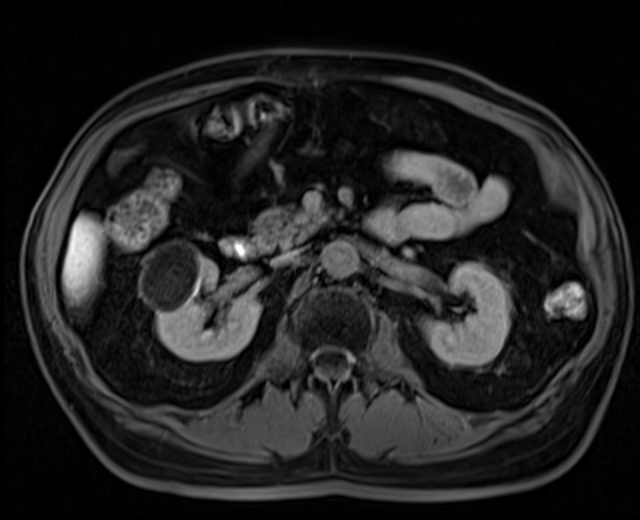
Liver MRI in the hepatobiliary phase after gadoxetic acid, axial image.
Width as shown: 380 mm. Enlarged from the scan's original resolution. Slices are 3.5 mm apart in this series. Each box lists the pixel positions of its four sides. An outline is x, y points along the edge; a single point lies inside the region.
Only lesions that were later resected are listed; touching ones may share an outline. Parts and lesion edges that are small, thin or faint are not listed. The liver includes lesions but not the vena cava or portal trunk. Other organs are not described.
{"liver": "outline (82, 212) (89, 212) (97, 222) (101, 236) (101, 267) (95, 285) (87, 294) (89, 297) (81, 303) (70, 303) (62, 289) (62, 262) (74, 222)", "right paraspinal musculature": "outline (270, 386) (282, 392) (289, 390) (292, 406) (312, 390) (323, 398) (323, 419) (307, 451) (230, 453) (212, 449) (192, 435) (194, 420) (232, 406) (233, 419) (241, 422) (246, 408) (257, 406)", "left paraspinal musculature": "outline (356, 390) (363, 394) (366, 404) (392, 390) (397, 390) (410, 406) (423, 400) (465, 420) (477, 437) (471, 445) (445, 455) (416, 455) (405, 459) (362, 455) (348, 441) (346, 428) (340, 421) (340, 406)"}
No resected lesion lies on this slice.